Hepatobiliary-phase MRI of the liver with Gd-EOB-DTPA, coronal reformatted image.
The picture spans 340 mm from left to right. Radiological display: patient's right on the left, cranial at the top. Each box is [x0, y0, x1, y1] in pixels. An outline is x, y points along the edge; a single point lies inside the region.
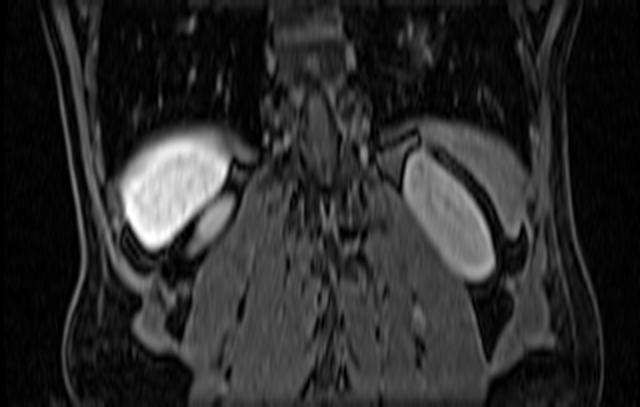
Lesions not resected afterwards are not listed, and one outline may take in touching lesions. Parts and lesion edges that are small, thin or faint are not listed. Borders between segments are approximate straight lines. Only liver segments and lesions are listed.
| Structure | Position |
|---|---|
| segment 6 | outline 139,164 225,164 225,173 217,190 193,210 166,242 149,248 128,219 124,202 128,176 |
| segment 7 | outline 181,136 198,136 201,141 210,141 225,163 142,163 155,147 162,147 165,141 178,141 |
This slice passes through no resected lesion.